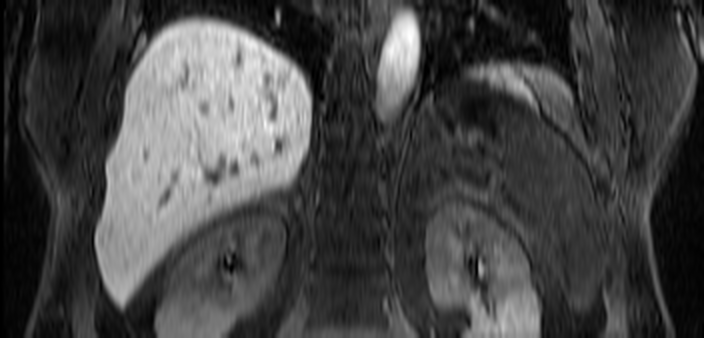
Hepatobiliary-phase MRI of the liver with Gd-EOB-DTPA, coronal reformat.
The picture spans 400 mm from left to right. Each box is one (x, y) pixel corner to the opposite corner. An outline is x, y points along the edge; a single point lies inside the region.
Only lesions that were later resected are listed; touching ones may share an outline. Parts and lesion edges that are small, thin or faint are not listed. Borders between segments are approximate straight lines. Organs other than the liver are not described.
{"Couinaud segment V": "(96, 153) to (177, 311)", "Couinaud segment VI": "(156, 153) to (305, 248)", "Couinaud segment VII": "(122, 21) to (311, 153)", "Couinaud segment VIII": "outline 121,126 150,127 153,132 178,132 181,137 190,137 191,141 182,142 173,152 112,152"}
No resected lesion lies on this slice.